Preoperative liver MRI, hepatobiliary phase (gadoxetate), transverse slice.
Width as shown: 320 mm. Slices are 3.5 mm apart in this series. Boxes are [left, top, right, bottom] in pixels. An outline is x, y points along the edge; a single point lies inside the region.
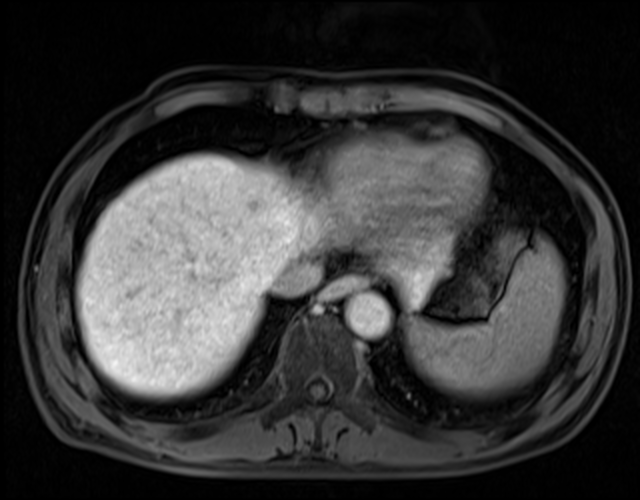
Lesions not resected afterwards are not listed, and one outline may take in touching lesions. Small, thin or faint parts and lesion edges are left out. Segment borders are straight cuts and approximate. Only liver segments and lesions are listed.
{"segment II": "(305, 226) and (430, 263)", "segment IV": "(232, 200)", "segment VII": "(149, 344)", "segment VIII": "(133, 251)"}
No resected lesion lies on this slice.